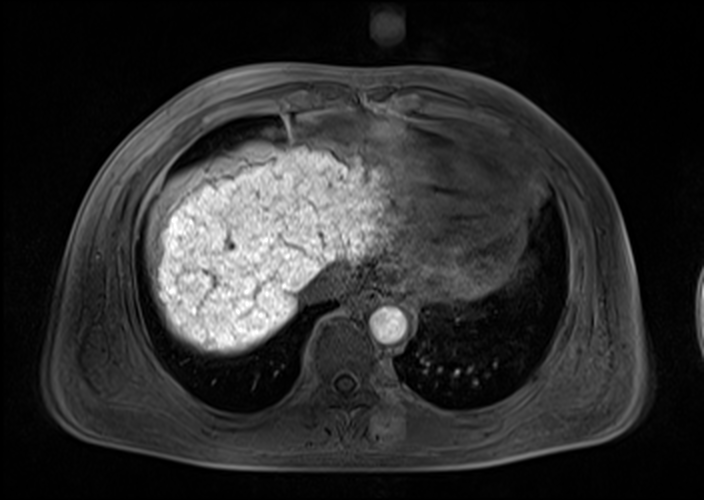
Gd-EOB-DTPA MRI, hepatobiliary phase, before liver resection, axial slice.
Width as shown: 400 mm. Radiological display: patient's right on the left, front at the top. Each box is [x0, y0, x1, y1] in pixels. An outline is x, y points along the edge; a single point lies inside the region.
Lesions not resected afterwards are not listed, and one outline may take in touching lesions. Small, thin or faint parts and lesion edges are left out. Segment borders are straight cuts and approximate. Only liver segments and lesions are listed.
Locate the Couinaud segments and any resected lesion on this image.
Segment II (left lateral section, superior) is seen at outline 308,152 325,152 338,160 359,156 381,164 391,172 389,237 367,259 352,259 347,255 330,259. Segment IV (left medial section) occupies outline 294,150 307,150 309,158 329,254 329,261 323,267 202,191 222,180 235,178 242,170 271,164. Segment VII (right posterior section, superior): outline 274,296 297,298 293,317 265,339 235,351 206,351 194,347 174,329 170,319 170,314 176,312. Segment VIII (right anterior section, superior) occupies outline 194,192 205,192 319,264 321,269 313,274 297,297 258,297 170,313 158,297 158,258 162,253 160,232 176,208.